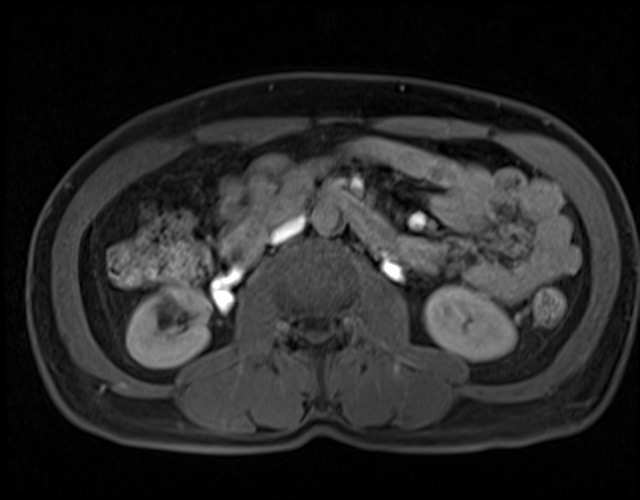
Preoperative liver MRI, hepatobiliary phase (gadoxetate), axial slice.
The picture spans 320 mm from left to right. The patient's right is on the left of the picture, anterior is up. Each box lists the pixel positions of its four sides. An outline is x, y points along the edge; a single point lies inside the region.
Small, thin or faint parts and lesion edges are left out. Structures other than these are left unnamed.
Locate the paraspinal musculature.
The right paraspinal musculature is seen at left=186, top=360, right=315, bottom=431. The left paraspinal musculature lies at left=328, top=348, right=453, bottom=427.